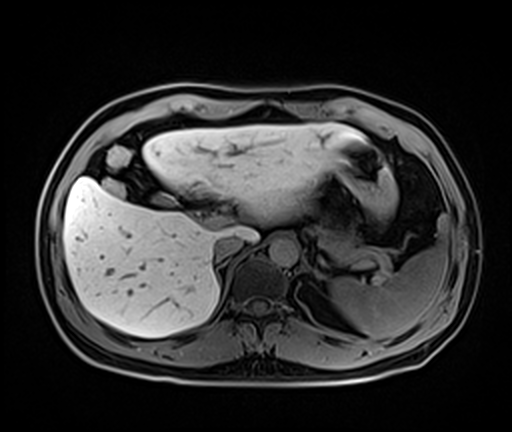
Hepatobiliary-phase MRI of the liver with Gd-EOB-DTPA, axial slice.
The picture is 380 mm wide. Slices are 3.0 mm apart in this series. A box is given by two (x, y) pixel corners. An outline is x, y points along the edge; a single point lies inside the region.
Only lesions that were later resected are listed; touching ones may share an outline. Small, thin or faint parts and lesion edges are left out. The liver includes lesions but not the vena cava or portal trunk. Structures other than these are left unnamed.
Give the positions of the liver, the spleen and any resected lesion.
Liver: outline (80, 178) (91, 180) (100, 190) (122, 202) (150, 212) (177, 210) (200, 228) (215, 230) (228, 224) (243, 224) (257, 230) (259, 237) (253, 241) (239, 235) (224, 235) (215, 245) (211, 240) (209, 265) (217, 276) (217, 303) (199, 325) (181, 335) (136, 335) (106, 323) (82, 303) (72, 287) (72, 272) (64, 251) (64, 210) (68, 192) and outline (202, 124) (351, 124) (354, 128) (369, 134) (377, 145) (370, 145) (365, 141) (354, 141) (346, 145) (339, 154) (341, 165) (330, 171) (319, 184) (315, 192) (315, 201) (307, 213) (276, 219) (262, 225) (247, 205) (235, 199) (182, 199) (177, 193) (168, 191) (148, 169) (142, 153) (142, 144) (154, 132). The spleen lies at outline (442, 214) (447, 216) (447, 271) (435, 299) (397, 335) (364, 333) (332, 303) (332, 282) (336, 278) (345, 278) (357, 282) (362, 288) (377, 288) (378, 284) (395, 278) (402, 273) (402, 266) (410, 256) (436, 247) (438, 218).
No lesion that was later resected is cut by this slice.